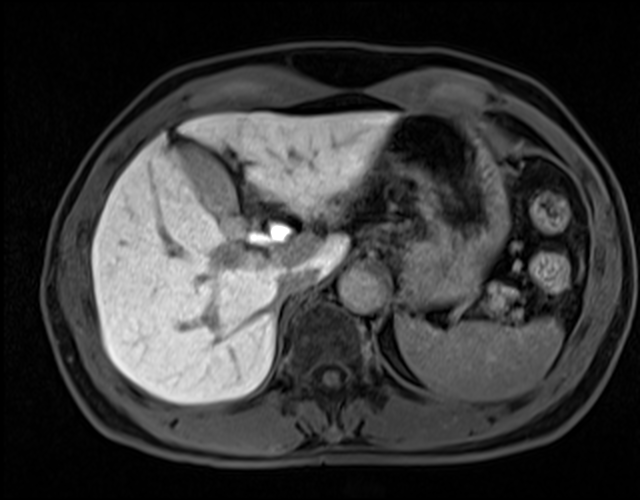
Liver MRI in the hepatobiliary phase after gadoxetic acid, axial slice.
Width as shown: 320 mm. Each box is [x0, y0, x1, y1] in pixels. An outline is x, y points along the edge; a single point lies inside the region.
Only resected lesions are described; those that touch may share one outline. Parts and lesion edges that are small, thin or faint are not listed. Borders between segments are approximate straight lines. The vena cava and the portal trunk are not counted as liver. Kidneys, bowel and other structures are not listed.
The liver is seen at outline 160,130 167,132 171,157 203,202 205,211 217,222 223,237 259,252 273,268 273,279 279,284 271,369 253,393 235,403 215,407 164,403 128,379 100,341 90,279 96,230 120,172 and outline 248,110 294,116 397,110 399,119 389,128 357,183 347,193 330,197 317,213 304,215 248,179 227,143 221,149 212,149 197,139 184,137 176,129 178,124 204,116 245,114 and outline 332,234 343,234 347,236 349,238 349,251 341,258 341,261 331,270 331,273 325,279 320,279 318,277 320,272 313,267 308,267 301,273 294,273 292,271 294,266 301,264 304,260 311,260 312,256 322,249 322,246. The spleen is seen at outline 400,314 412,324 421,322 436,334 449,334 462,324 505,330 553,320 561,334 559,349 541,377 517,393 501,399 460,399 430,387 412,369 400,347 396,323.